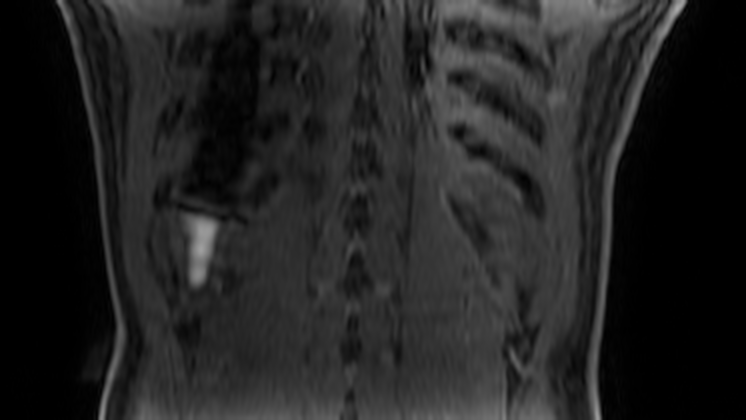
Hepatobiliary-phase MRI of the liver with Gd-EOB-DTPA, coronal reformat.
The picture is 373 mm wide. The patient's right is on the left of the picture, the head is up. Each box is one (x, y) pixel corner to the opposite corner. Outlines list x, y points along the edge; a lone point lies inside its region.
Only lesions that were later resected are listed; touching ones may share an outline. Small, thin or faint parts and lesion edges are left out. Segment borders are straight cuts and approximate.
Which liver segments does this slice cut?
Segment VI.